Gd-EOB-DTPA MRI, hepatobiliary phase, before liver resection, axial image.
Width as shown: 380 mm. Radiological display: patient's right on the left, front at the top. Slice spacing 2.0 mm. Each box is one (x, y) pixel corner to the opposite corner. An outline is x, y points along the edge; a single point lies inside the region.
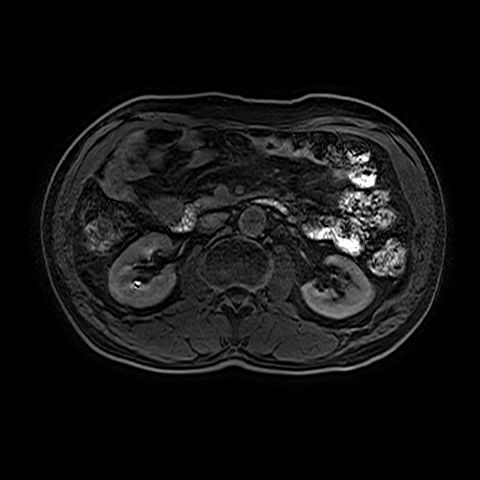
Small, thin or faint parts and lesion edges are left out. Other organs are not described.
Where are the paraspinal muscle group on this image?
The right paraspinal muscle group lies at outline 197,307 206,307 228,318 231,325 230,335 224,333 221,335 221,349 210,353 202,353 199,350 194,358 180,358 150,349 131,335 133,326. The left paraspinal muscle group occupies outline 268,311 333,334 336,338 335,348 322,357 310,360 281,360 272,355 253,352 248,347 252,337 243,335 242,321 252,313 262,314.